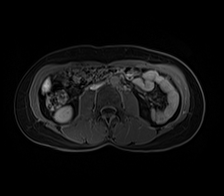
Gd-EOB-DTPA MRI, hepatobiliary phase, before liver resection, axial image.
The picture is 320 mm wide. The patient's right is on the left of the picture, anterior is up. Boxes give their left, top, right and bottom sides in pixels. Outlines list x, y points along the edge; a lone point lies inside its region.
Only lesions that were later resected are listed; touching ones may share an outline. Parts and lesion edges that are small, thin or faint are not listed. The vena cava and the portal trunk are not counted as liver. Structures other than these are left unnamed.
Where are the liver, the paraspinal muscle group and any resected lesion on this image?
The liver lies at outline (46, 80) (48, 80) (49, 81) (49, 85) (46, 90) (44, 90) (43, 89) (43, 85). The right paraspinal muscle group lies at outline (82, 120) (90, 123) (93, 128) (95, 127) (95, 123) (102, 122) (105, 127) (103, 139) (97, 143) (88, 143) (85, 139) (82, 142) (79, 142) (61, 131) (62, 126) (76, 126) (76, 124). The left paraspinal muscle group lies at outline (128, 117) (134, 118) (141, 125) (149, 129) (153, 129) (155, 131) (153, 138) (139, 144) (137, 144) (135, 141) (130, 141) (127, 144) (118, 143) (113, 136) (114, 127) (118, 123) (122, 123) (123, 127) (126, 129) (126, 118).